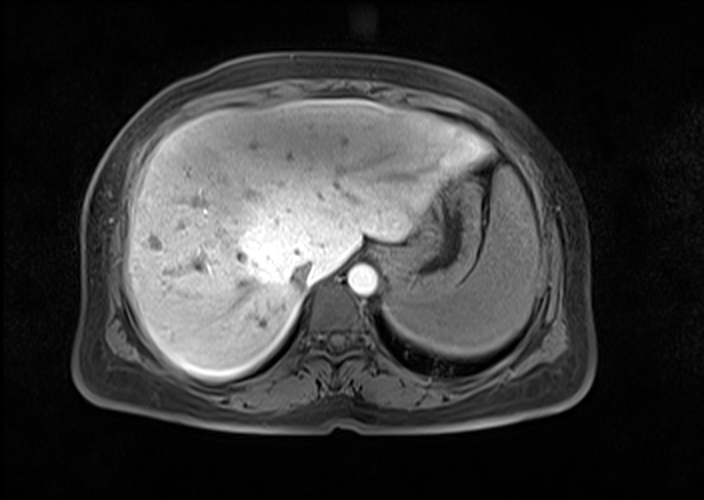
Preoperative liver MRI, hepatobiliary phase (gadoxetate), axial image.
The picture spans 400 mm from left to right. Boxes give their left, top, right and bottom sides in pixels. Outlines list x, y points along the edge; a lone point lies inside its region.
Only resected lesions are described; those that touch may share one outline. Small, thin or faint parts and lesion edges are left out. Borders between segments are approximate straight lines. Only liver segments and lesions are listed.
Segment I (caudate lobe) occupies left=302, top=224, right=361, bottom=289. Segment II (left lateral section, superior) is seen at left=328, top=98, right=491, bottom=241. Segment IV (left medial section) is seen at outline (294, 98) (327, 98) (329, 114) (335, 223) (318, 227) (303, 245) (190, 121) (206, 110) (247, 108). Segment VII (right posterior section, superior): left=130, top=274, right=301, bottom=379. Segment VIII (right anterior section, superior) is seen at outline (186, 122) (193, 124) (301, 244) (303, 263) (293, 273) (157, 289) (132, 289) (128, 285) (130, 184) (154, 144) (178, 124). The hepatic lesion lies at left=148, top=234, right=161, bottom=251, in segment VIII, longest diameter 11 mm here, hypointense to the surrounding liver.